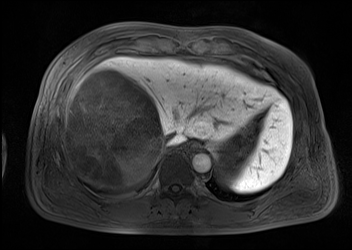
Liver MRI in the hepatobiliary phase after gadoxetic acid, transverse slice.
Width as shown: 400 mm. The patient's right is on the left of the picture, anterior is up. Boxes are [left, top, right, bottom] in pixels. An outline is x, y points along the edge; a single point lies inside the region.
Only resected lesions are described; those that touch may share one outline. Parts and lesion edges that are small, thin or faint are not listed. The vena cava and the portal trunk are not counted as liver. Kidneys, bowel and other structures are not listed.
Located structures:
- Liver: [62, 56, 292, 192]
- Hepatic lesion: [65, 68, 163, 187]; measuring 138 mm on this slice; darker than the surrounding parenchyma